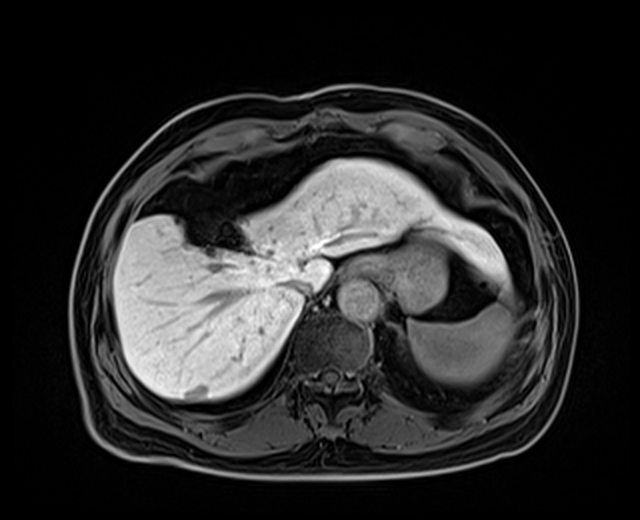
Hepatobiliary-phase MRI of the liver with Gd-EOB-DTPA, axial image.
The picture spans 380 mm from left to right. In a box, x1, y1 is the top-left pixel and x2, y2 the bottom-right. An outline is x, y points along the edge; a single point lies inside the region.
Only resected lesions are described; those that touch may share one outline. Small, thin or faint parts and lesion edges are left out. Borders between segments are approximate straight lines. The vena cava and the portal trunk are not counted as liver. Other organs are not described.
The liver lies at outline 332,160 373,160 405,172 444,212 495,242 509,287 435,227 414,223 383,243 328,257 331,273 319,289 292,277 287,285 301,296 301,309 277,353 245,387 207,399 150,389 124,355 114,305 114,272 130,226 171,216 190,246 249,254 254,248 242,224 281,204. The spleen is seen at x1=408 y1=306 x2=511 y2=383.
No lesion that was later resected is cut by this slice.